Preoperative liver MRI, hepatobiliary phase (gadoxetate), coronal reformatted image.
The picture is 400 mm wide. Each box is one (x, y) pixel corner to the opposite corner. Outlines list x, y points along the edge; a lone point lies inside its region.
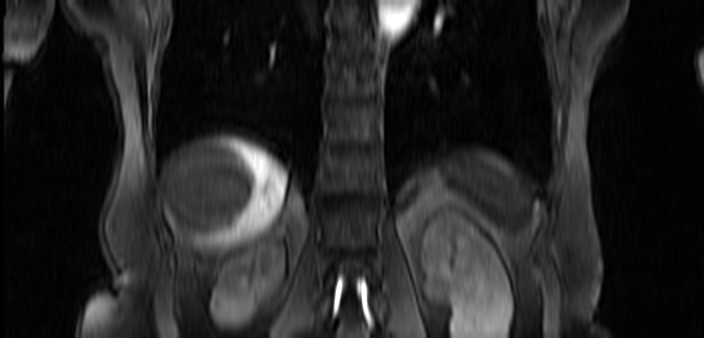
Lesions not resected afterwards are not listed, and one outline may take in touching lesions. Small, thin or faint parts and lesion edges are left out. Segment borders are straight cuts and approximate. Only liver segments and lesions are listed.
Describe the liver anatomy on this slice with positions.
Segment VI: (212, 211). Segment VII lies at (213, 158). Lesion: (162, 137) to (255, 231), in segments VI and VII, 56 mm across on this slice, hypointense to the surrounding liver.